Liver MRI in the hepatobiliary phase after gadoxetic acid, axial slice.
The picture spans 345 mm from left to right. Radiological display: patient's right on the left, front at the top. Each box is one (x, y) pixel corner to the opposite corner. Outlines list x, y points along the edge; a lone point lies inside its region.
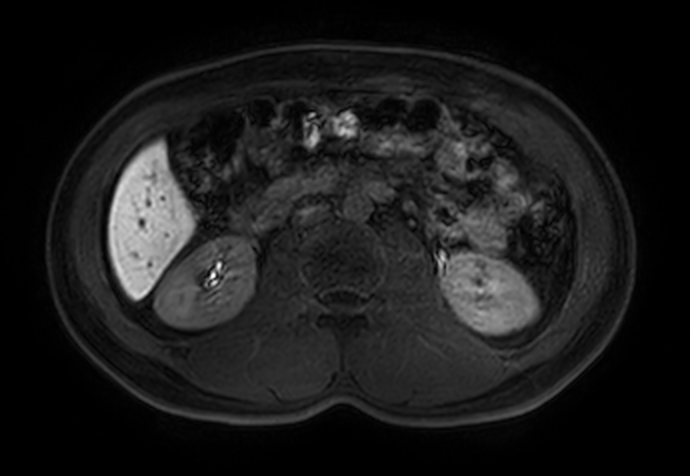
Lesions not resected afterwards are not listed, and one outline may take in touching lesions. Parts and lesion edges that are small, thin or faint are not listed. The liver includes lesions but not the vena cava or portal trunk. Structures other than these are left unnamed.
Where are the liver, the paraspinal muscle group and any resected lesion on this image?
The liver occupies (110, 144) to (191, 297). The right paraspinal muscle group lies at (186, 322) to (335, 397). The left paraspinal muscle group is seen at (348, 322) to (499, 401).
No lesion that was later resected is cut by this slice.